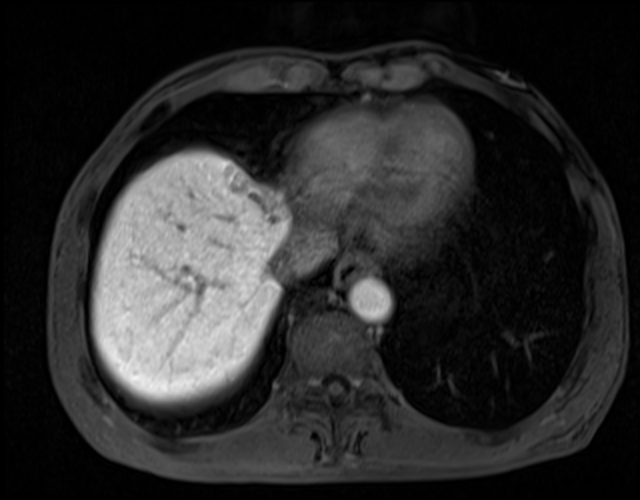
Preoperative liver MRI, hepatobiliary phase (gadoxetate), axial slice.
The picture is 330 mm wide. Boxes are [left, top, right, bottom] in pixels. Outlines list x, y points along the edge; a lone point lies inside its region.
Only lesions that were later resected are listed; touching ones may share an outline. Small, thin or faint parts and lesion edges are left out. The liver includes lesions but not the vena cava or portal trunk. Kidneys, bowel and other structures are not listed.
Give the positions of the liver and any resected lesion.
The liver lies at [92, 148, 293, 405].